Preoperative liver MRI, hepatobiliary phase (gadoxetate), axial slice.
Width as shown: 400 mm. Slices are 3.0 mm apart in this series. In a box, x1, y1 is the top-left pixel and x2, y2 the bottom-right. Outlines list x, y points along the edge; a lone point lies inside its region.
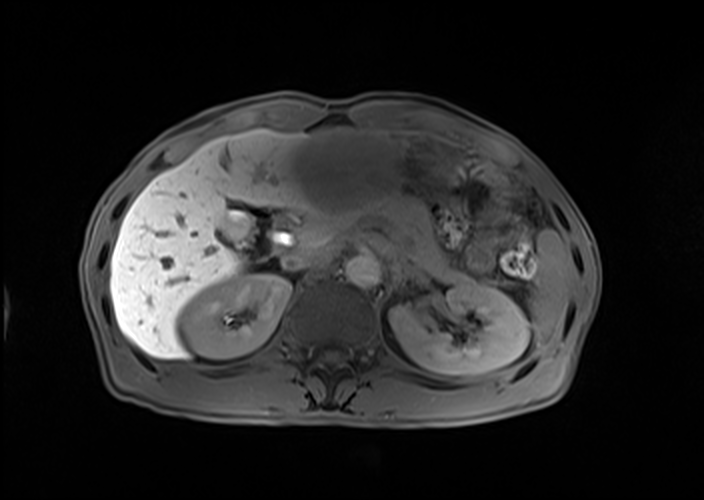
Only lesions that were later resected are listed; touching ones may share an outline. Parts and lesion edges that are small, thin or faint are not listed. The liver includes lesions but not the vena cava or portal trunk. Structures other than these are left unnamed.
Anatomy and findings:
- Liver: outline 254,128 275,128 278,134 369,128 397,136 401,187 397,195 361,217 338,217 307,205 254,205 245,199 226,199 225,211 213,226 213,237 239,254 241,267 206,287 177,314 177,341 191,359 148,355 120,331 110,293 110,260 124,214 154,178 185,164 206,142
- Spleen: outline 548,228 557,234 565,246 567,277 563,313 551,337 546,341 534,319 534,308 542,278 548,269 546,258 538,251 538,238
- Right paraspinal musculature: outline 262,364 291,368 298,388 304,387 306,378 321,380 323,395 314,399 304,389 301,409 252,411 192,401 164,383 168,376 178,374 215,380 216,376
- Left paraspinal musculature: outline 374,370 403,376 430,390 491,388 493,397 485,405 461,411 373,415 360,415 359,411 348,407 347,397 338,401 336,392 342,380 351,380 358,388 363,388 368,385 368,376
- Focal liver lesion: outline 328,128 351,128 356,132 397,136 401,150 401,187 397,195 341,217 333,211 312,207 306,196 290,183 286,162 302,142 318,130; measuring 67 mm on this slice; hypointense relative to the liver